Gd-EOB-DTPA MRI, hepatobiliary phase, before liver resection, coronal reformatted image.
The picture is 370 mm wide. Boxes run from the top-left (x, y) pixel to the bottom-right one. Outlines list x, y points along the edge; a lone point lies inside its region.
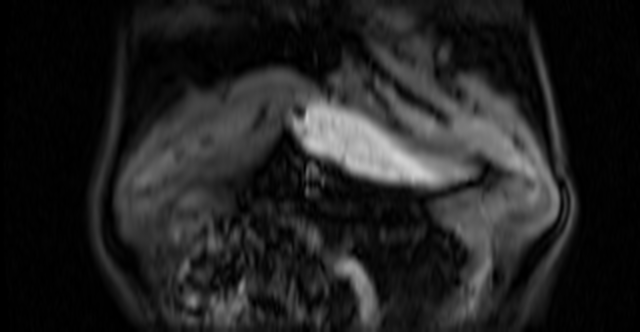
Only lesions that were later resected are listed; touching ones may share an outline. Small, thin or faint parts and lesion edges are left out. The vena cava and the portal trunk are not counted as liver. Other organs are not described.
The liver occupies outline 307,104 332,104 347,114 358,114 369,125 375,125 379,133 386,135 405,156 411,156 428,171 429,180 379,181 376,175 356,175 333,155 315,155 292,123 292,110 304,109.
No resected lesion lies on this slice.